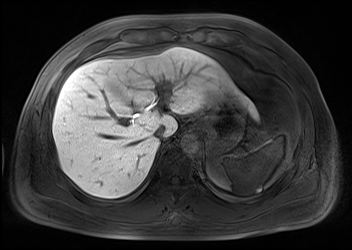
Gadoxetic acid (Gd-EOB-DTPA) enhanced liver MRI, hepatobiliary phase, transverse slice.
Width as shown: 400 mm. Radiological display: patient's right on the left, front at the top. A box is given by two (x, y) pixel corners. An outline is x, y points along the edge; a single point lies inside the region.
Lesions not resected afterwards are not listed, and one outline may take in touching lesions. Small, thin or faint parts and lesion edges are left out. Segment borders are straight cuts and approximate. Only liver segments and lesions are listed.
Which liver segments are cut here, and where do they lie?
Segment I: (157, 114)-(177, 137). Segment III occupies outline (172, 47) (191, 49) (216, 61) (226, 71) (239, 90) (254, 104) (261, 121) (257, 122) (242, 103) (228, 92) (213, 97) (194, 112) (185, 114) (174, 112) (169, 105) (171, 88) (162, 83) (155, 56). Segment IV occupies outline (148, 56) (155, 57) (161, 82) (162, 113) (156, 119) (112, 99) (101, 92) (86, 87) (69, 77) (71, 73) (81, 66) (99, 59) (132, 59). Segment VII is seen at outline (153, 135) (159, 140) (159, 144) (152, 163) (141, 183) (127, 194) (117, 197) (102, 197) (91, 194) (72, 181) (62, 169). Segment VIII is seen at outline (68, 76) (68, 78) (86, 88) (101, 93) (112, 100) (156, 120) (158, 125) (156, 130) (152, 135) (62, 168) (52, 132) (52, 126) (56, 100) (61, 87).
No lesion that was later resected is cut by this slice.